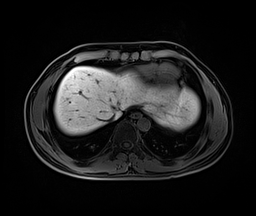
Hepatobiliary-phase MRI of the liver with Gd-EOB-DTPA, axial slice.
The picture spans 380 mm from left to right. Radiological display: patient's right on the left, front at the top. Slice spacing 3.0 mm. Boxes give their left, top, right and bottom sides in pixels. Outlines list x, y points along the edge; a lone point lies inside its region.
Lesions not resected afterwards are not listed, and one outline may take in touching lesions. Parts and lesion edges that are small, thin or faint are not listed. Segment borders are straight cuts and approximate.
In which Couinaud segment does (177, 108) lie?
Segment II.
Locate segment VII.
Outline (55, 117) (105, 119) (106, 121) (102, 125) (98, 126) (96, 128) (86, 133) (72, 134) (66, 132) (64, 130) (63, 130) (61, 127) (60, 127) (60, 126) (56, 121).
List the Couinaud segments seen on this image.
Segments I, II, IV, VII and VIII.
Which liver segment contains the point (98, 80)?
Segment IV.
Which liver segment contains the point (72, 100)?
Segment VIII.